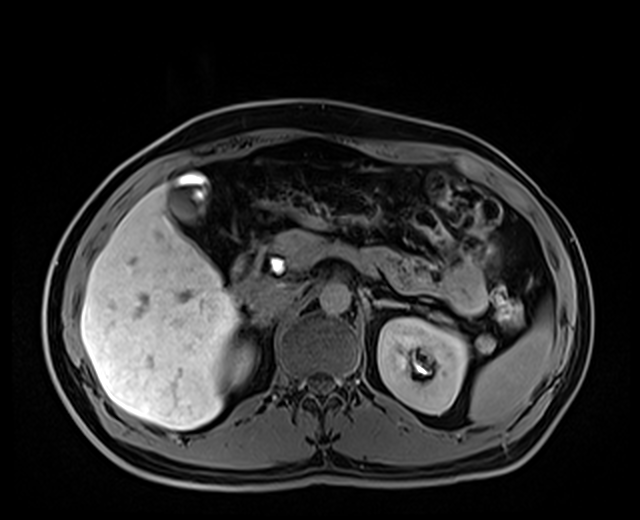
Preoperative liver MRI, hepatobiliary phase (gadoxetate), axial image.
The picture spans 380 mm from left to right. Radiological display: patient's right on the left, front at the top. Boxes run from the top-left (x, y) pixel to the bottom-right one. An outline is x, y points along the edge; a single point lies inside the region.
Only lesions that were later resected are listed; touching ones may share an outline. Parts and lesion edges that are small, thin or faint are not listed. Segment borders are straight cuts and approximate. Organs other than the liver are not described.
Segment IV (left medial section) lies at outline 156,188 163,188 163,191 165,192 165,209 160,209 155,203 152,203 149,199 144,197 146,194 149,194. Segment V (right anterior section, inferior): outline 142,198 163,210 179,237 215,270 233,309 82,333 82,312 92,266 118,224. Segment VI (right posterior section, inferior) is seen at outline 230,310 235,312 237,319 219,356 217,393 221,407 211,419 189,429 166,427 118,405 104,389 82,337 84,332.
This slice passes through no resected lesion.